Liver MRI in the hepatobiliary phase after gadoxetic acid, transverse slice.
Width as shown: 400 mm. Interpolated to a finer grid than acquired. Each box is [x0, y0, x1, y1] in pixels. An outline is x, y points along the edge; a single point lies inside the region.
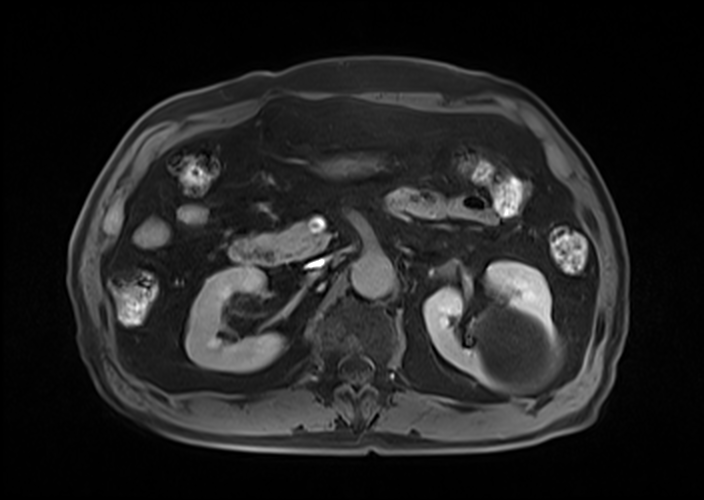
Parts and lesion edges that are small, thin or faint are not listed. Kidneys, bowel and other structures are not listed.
Right paraspinal muscle group (erector spinae): outline 278,398 313,398 326,410 334,400 345,400 353,413 347,423 336,415 329,431 308,433 303,425 296,425 291,433 274,435 206,427 192,421 186,411 188,404 198,402 245,410. Left paraspinal muscle group (erector spinae): outline 372,396 384,410 391,410 396,398 478,416 519,406 535,421 521,431 477,437 372,431 380,419 377,413 371,419 364,415.